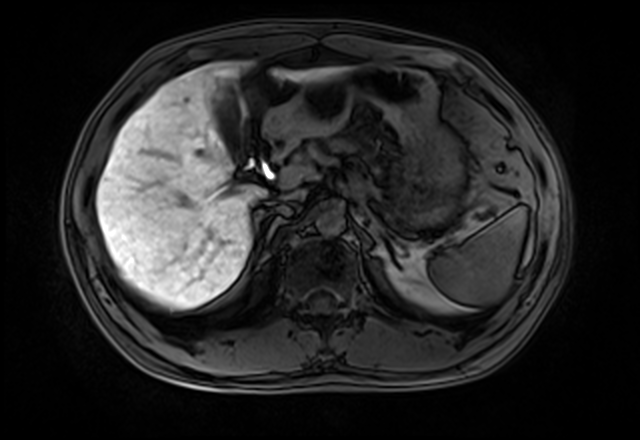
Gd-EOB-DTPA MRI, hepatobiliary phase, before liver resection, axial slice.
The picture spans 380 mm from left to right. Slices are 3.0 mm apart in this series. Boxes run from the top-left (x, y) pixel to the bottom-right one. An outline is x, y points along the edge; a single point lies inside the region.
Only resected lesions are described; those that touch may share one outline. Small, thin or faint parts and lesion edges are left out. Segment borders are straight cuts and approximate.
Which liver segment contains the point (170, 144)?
Couinaud segment V.
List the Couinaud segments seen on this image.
Couinaud segments III, IV, V and VI.